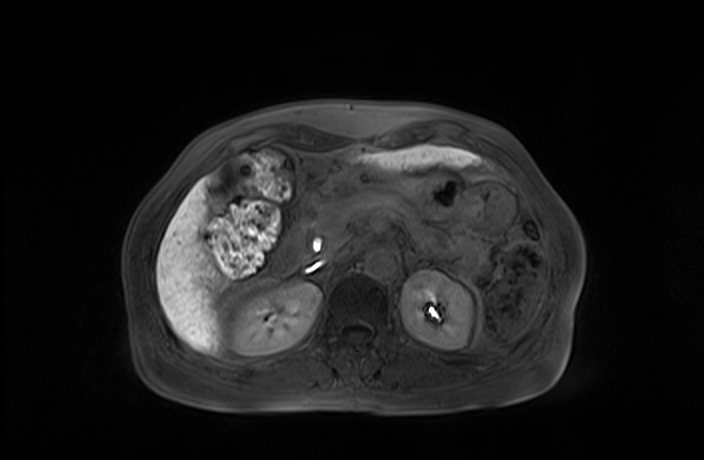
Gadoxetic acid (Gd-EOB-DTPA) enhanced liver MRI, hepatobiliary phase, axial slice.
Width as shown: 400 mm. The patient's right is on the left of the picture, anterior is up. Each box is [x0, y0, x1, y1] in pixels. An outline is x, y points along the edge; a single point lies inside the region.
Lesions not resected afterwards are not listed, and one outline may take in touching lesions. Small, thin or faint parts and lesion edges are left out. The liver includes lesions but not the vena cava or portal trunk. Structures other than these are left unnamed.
Liver: [158, 176, 217, 349] and [364, 146, 479, 171]. The spleen is seen at [484, 242, 545, 341]. The right paraspinal muscle group lies at (291, 375). The left paraspinal muscle group is seen at (414, 371).
No resected lesion lies on this slice.